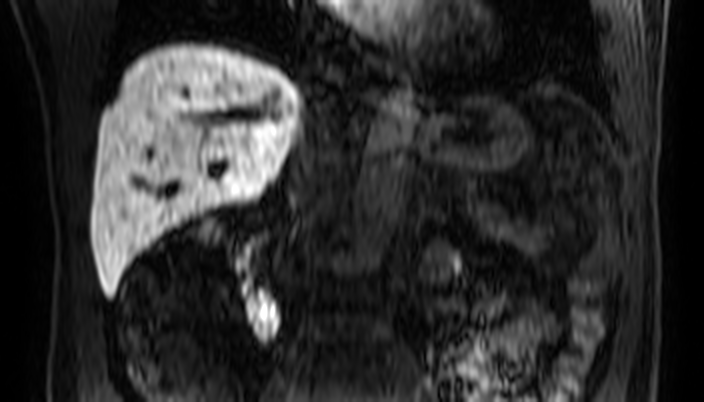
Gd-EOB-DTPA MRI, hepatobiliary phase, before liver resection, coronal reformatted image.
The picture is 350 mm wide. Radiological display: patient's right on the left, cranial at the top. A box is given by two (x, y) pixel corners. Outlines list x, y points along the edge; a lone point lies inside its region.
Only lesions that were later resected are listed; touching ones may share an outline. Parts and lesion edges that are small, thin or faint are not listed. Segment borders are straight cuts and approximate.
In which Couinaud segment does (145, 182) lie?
S5.
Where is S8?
Outline (169, 44) (181, 45) (187, 67) (197, 73) (211, 131) (100, 132) (102, 117) (120, 95) (126, 73) (137, 60).
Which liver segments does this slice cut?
S5, S6, S7 and S8.